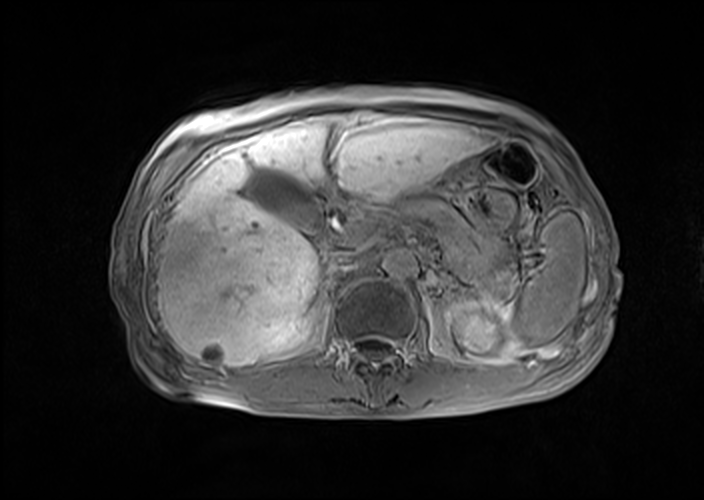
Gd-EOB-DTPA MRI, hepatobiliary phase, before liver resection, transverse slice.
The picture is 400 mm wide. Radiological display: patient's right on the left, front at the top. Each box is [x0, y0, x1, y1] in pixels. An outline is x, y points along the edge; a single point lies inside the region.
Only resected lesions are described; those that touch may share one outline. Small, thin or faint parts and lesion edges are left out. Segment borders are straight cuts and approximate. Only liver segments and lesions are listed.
{"segment III (left lateral section, inferior)": "(381, 162)", "segment IV (left medial section)": "(298, 152)", "segment V (right anterior section, inferior)": "(217, 238)", "segment VI (right posterior section, inferior)": "(240, 325)"}